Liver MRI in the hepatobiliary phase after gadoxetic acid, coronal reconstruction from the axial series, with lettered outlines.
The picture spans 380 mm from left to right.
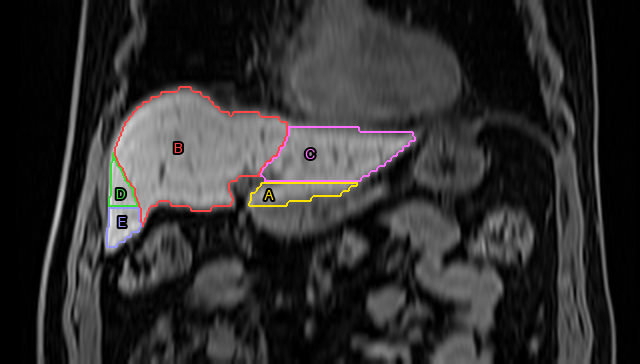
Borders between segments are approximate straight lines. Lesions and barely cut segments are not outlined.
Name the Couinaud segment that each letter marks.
A: Couinaud segment III
B: Couinaud segment IV
C: Couinaud segment II
D: Couinaud segment VIII
E: Couinaud segment V